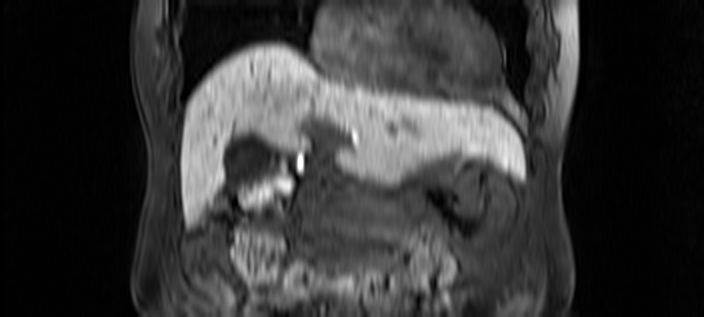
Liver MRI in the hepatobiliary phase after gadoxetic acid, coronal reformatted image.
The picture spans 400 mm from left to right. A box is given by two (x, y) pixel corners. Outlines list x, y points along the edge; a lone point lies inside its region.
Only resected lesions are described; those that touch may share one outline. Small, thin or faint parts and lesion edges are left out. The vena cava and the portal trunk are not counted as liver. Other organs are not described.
Liver: outline (263, 42) (295, 48) (339, 85) (498, 111) (517, 133) (525, 178) (462, 152) (429, 157) (396, 184) (354, 178) (336, 162) (352, 138) (310, 121) (306, 152) (233, 136) (221, 188) (185, 226) (190, 96) (227, 58).
No resected lesion lies on this slice.